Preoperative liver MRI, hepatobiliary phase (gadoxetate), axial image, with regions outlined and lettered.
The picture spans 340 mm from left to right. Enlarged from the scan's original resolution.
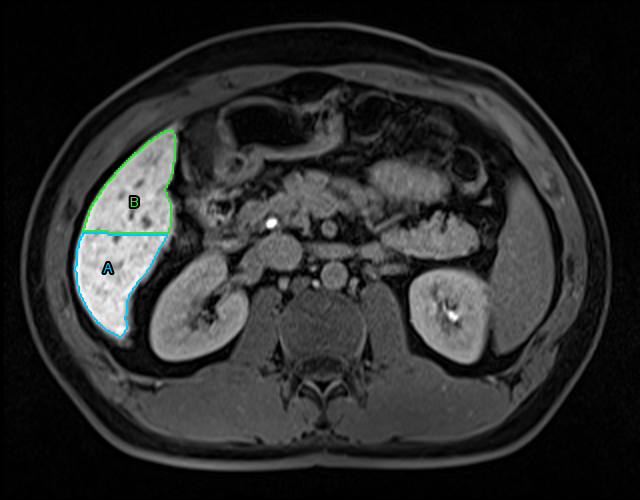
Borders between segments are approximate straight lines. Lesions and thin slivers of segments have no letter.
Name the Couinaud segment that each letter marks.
A: segment 6
B: segment 5